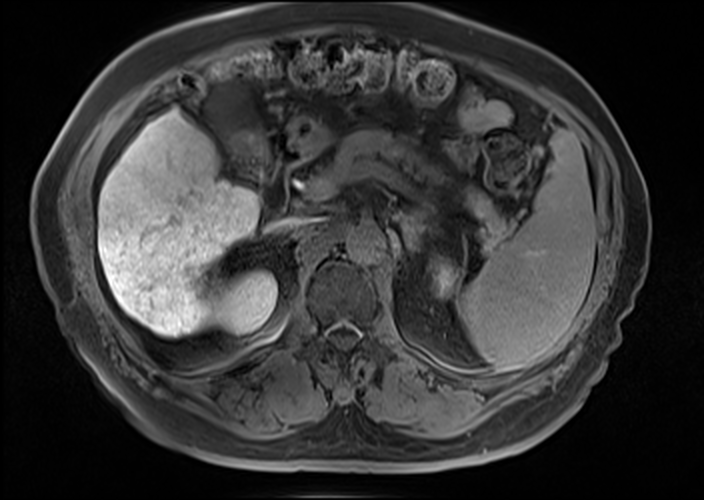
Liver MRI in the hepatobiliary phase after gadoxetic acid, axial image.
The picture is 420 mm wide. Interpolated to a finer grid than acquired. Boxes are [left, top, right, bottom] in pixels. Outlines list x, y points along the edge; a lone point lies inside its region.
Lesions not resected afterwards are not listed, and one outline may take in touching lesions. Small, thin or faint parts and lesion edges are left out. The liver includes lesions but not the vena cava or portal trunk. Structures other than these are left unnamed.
Located structures:
- Liver: outline 172,108 179,108 181,115 211,140 217,158 215,181 227,178 234,186 249,188 259,204 255,235 228,243 221,253 197,266 195,291 207,304 209,317 197,331 181,337 154,333 124,311 110,291 98,253 98,204 112,168 146,124
- Spleen: outline 560,132 575,138 583,156 593,216 583,291 545,345 519,361 490,361 476,349 466,325 464,294 480,281 494,252 536,213 536,200 550,177 552,140
- Right paraspinal muscle group (erector spinae): outline 278,350 293,350 320,386 320,364 335,372 335,387 323,388 325,411 315,419 304,417 271,429 244,425 224,413 214,401 220,384 231,380 255,394 250,370
- Left paraspinal muscle group (erector spinae): outline 358,362 375,364 369,383 380,390 390,364 407,364 432,394 473,390 481,396 483,409 453,425 420,427 415,421 370,417 350,373
No lesion that was later resected is cut by this slice.